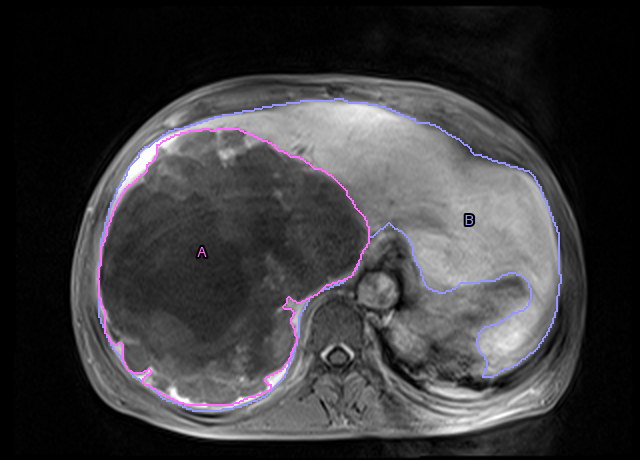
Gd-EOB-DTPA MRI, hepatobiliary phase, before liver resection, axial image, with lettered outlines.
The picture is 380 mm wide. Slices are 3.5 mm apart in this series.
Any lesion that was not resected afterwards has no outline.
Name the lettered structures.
A: lesion (later resected)
B: liver